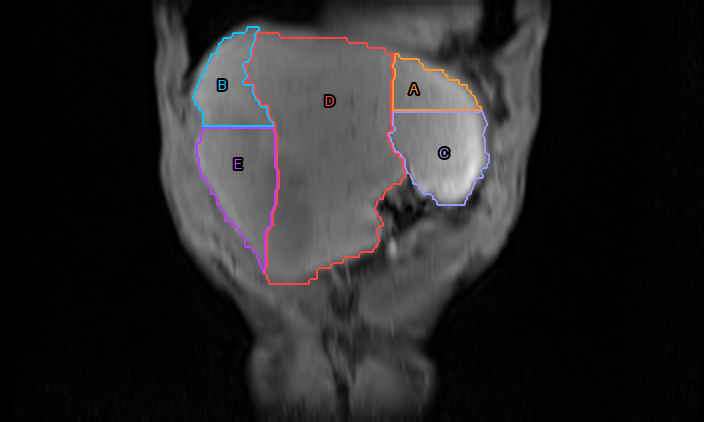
Gadoxetic acid (Gd-EOB-DTPA) enhanced liver MRI, hepatobiliary phase, coronal reformat, with lettered outlines.
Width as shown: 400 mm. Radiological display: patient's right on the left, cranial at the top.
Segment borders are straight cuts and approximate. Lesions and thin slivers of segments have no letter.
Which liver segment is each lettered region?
A: Couinaud segment II
B: Couinaud segment VIII
C: Couinaud segment III
D: Couinaud segment IV
E: Couinaud segment V